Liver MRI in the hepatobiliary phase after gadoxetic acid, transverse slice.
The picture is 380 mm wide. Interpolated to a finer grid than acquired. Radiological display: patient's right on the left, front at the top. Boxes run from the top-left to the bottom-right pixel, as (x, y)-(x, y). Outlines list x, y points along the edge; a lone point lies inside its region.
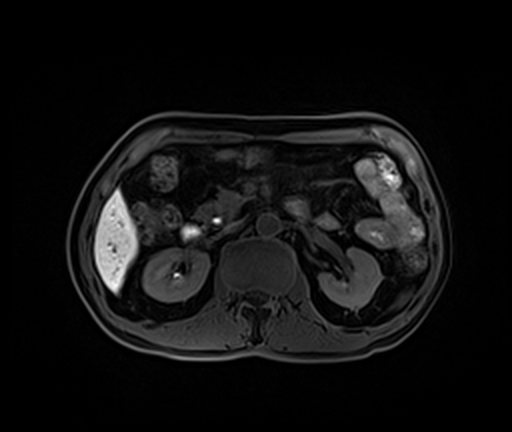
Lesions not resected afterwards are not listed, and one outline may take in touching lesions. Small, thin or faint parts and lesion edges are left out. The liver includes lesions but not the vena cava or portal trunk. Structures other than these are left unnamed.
The liver occupies (94, 190)-(135, 291). Spleen: (394, 288)-(411, 307). Right paraspinal musculature: (152, 306)-(251, 347). Left paraspinal musculature: (260, 310)-(365, 351).
No resected lesion lies on this slice.